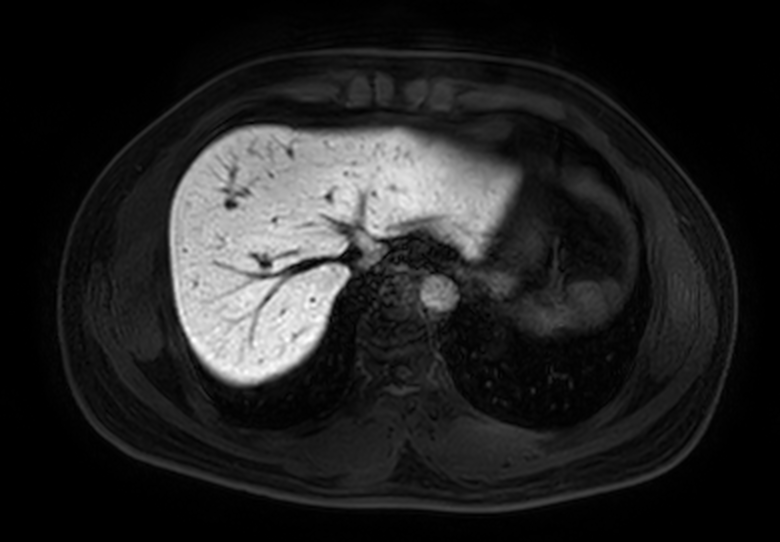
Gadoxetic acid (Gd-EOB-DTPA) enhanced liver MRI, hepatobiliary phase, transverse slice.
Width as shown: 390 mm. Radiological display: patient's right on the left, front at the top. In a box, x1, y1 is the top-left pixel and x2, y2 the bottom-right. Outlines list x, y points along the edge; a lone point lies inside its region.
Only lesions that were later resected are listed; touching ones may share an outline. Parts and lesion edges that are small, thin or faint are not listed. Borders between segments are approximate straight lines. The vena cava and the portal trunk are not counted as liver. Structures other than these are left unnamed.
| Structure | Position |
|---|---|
| liver | x1=166 y1=128 x2=521 y2=381 |
| spleen | x1=522 y1=282 x2=617 y2=333 |
No lesion that was later resected is cut by this slice.